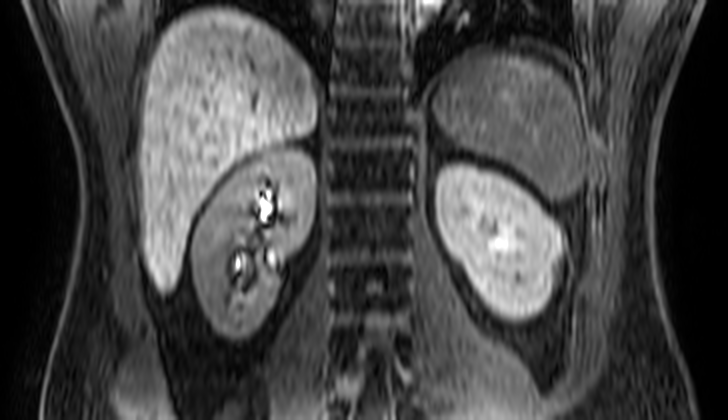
Preoperative liver MRI, hepatobiliary phase (gadoxetate), coronal reconstruction from the axial series.
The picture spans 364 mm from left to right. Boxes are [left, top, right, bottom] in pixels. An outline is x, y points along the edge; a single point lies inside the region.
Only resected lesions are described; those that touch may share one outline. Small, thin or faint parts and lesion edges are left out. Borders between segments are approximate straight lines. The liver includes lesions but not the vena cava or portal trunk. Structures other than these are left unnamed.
{"liver": "outline 195,8 236,8 276,32 297,53 311,77 315,118 302,135 249,151 217,177 191,217 175,282 170,287 159,287 148,266 144,246 144,181 140,166 144,105 152,65 168,29", "spleen": "outline 465,52 512,52 525,60 546,64 565,81 577,105 579,121 579,182 568,195 541,195 518,167 492,155 477,155 442,126 432,97 440,94 448,69"}